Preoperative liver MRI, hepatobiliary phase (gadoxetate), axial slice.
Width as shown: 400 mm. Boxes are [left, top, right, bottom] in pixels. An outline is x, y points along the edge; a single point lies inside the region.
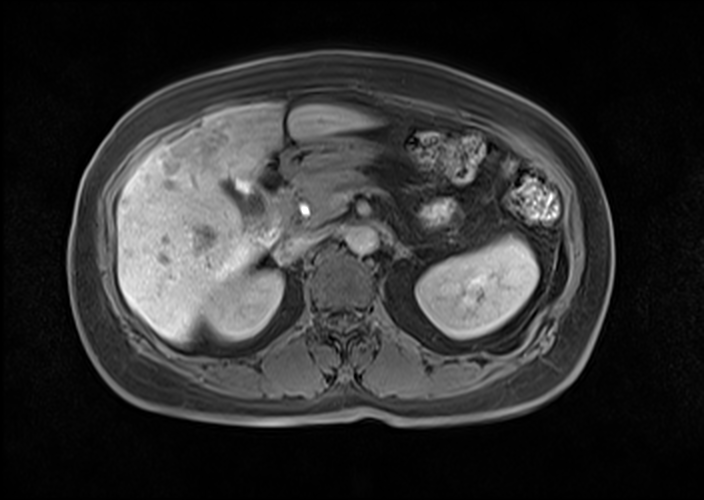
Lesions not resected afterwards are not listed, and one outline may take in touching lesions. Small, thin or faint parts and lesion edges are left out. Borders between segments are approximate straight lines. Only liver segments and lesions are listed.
Segment III: outline 300,104 341,104 387,120 387,125 338,131 321,139 296,139 288,131 288,116. Segment IV is seen at outline 258,100 283,102 281,149 269,154 265,167 253,179 234,181 202,133 202,122 212,112. Segment V occupies outline 194,130 201,130 229,174 223,178 221,187 237,202 245,229 257,246 259,259 235,281 120,289 118,198 130,176 152,152 162,146 171,146. Segment VI: outline 216,282 233,283 195,322 193,339 187,345 176,345 156,333 124,297 124,290. Lesion 1 occupies outline 124,198 129,198 131,200 131,203 129,205 124,205 122,203 122,200, located in segment V, longest diameter 6 mm here. Lesion 2 lies at outline 142,174 147,174 151,178 151,181 149,183 144,183 140,179 140,176, lying in segment V, longest diameter 7 mm here.